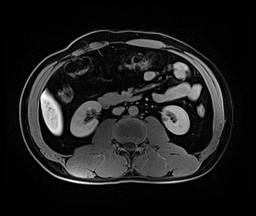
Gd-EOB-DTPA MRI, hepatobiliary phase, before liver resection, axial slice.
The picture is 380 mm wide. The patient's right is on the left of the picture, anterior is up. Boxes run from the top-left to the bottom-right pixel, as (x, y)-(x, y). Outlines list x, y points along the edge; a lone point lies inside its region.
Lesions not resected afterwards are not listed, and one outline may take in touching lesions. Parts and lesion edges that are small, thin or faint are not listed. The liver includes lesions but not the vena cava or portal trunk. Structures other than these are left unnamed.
The liver is seen at (41, 92)-(61, 134). The right paraspinal muscle group occupies (66, 152)-(127, 176). The left paraspinal muscle group occupies (134, 152)-(199, 176).
No resected lesion lies on this slice.